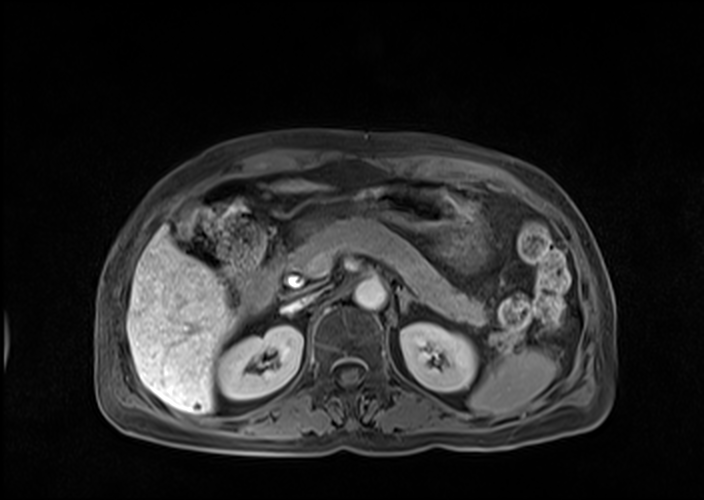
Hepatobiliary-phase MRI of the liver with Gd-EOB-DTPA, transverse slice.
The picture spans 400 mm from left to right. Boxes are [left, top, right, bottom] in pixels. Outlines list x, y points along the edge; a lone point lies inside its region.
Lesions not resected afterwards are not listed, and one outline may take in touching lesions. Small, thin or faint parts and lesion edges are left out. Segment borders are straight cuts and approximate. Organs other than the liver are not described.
Couinaud segment V lies at [126, 226, 227, 325]. Couinaud segment VI: [126, 314, 235, 413].
This slice passes through no resected lesion.